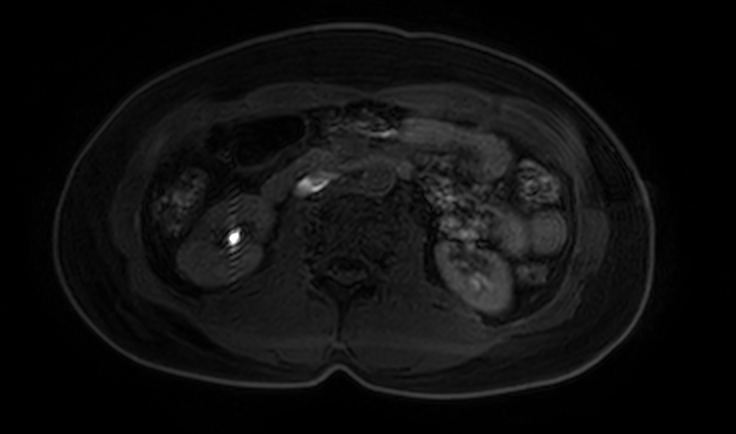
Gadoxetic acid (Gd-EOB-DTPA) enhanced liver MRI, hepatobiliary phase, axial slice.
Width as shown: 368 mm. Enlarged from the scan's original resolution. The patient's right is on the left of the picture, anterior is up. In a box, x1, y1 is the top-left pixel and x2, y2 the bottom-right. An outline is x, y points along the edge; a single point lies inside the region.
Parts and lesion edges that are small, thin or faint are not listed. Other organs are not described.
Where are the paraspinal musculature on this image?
The right paraspinal musculature is seen at outline 290,278 297,278 303,291 331,314 329,345 317,359 266,363 230,347 206,327 202,319 206,306 255,298. Left paraspinal musculature: outline 394,296 415,296 452,318 483,326 487,343 467,359 429,371 366,363 363,357 354,355 348,343 350,316 358,308.